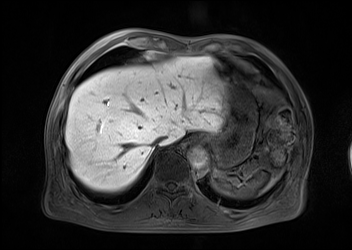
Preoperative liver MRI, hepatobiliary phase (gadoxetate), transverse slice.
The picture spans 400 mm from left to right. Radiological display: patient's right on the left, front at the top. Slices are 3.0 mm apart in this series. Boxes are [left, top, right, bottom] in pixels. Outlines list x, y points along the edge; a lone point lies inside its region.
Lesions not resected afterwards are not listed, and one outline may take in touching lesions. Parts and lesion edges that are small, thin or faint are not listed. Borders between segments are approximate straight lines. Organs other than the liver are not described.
{"segment I": "outline 173,126 181,127 181,128 185,131 185,134 172,143 166,145 159,145 159,143 168,137 165,135 165,129", "segment II": "[166, 56, 224, 131]", "segment IV": "outline 164,61 165,61 165,126 167,127 164,129 94,74 104,69 113,67 119,68 129,65 154,67 163,63", "segment VII": "[66, 145, 153, 192]", "segment VIII": "outline 93,74 164,130 164,135 158,136 150,144 66,144 65,126 69,103 73,92 77,86"}